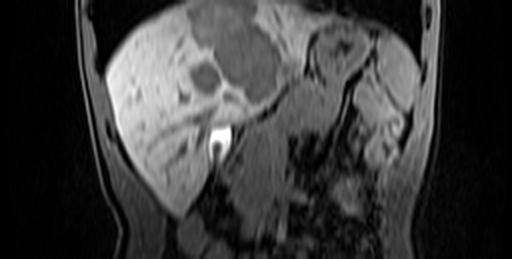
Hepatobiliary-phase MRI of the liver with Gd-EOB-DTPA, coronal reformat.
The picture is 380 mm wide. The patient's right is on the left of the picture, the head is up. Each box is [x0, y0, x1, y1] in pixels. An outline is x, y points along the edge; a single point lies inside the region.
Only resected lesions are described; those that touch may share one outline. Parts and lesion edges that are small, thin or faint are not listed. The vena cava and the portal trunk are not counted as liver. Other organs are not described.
The liver is seen at outline 184,0 285,0 287,4 314,12 331,23 309,33 301,71 283,80 271,99 257,112 251,112 241,120 214,120 210,112 207,114 205,180 187,209 183,213 172,213 136,168 118,132 106,78 114,53 138,25. The spleen lies at outline 379,40 402,40 415,57 417,75 411,90 411,108 400,108 396,104 396,98 386,87 384,78 378,75 378,65 382,59 376,55. Hepatic lesion: outline 202,0 255,0 253,23 279,45 279,67 291,69 277,78 263,104 248,104 244,90 227,84 221,73 212,96 194,87 186,69 214,55 213,48 201,48 190,35 186,9, longest diameter 91 mm here, darker than the surrounding parenchyma.